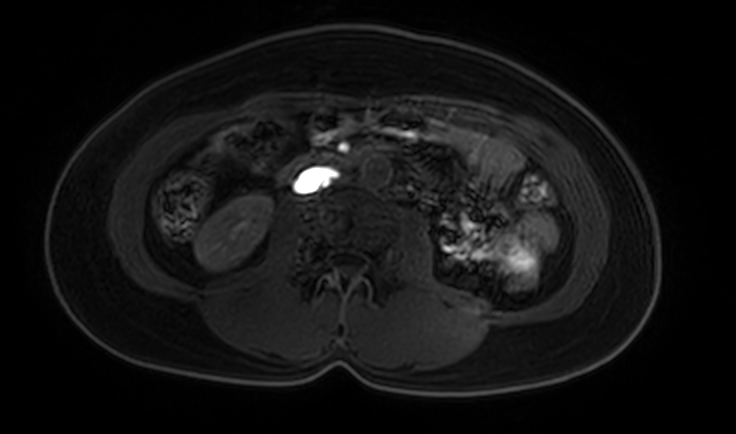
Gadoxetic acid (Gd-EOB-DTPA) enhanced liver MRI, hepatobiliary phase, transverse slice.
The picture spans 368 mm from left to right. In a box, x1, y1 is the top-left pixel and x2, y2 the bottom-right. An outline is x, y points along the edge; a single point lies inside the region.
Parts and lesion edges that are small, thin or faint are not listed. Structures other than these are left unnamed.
On this slice:
- Right paraspinal muscle group (erector spinae): x1=206 y1=278 x2=341 y2=361
- Left paraspinal muscle group (erector spinae): x1=348 y1=290 x2=485 y2=369